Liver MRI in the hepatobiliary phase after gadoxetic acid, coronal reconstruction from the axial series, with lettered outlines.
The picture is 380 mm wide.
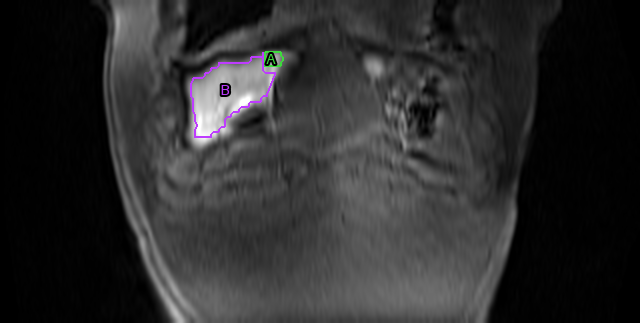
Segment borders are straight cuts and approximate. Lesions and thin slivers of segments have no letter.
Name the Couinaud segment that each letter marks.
A: segment 2
B: segment 4